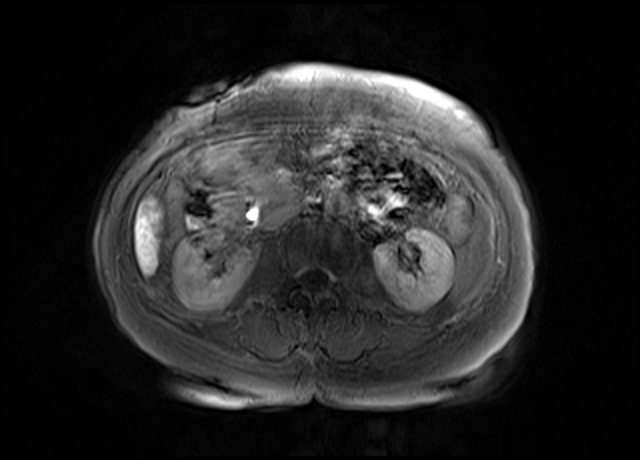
Preoperative liver MRI, hepatobiliary phase (gadoxetate), transverse slice.
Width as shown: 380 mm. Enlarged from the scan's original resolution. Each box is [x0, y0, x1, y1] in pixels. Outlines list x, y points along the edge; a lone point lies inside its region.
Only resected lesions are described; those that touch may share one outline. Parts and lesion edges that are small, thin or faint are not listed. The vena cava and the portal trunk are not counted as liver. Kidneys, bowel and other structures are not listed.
Liver: [136, 198, 157, 269]. The spleen occupies [450, 222, 491, 307]. Right back muscle group (paraspinal): (258, 333). The left back muscle group (paraspinal) lies at [322, 314, 429, 363].